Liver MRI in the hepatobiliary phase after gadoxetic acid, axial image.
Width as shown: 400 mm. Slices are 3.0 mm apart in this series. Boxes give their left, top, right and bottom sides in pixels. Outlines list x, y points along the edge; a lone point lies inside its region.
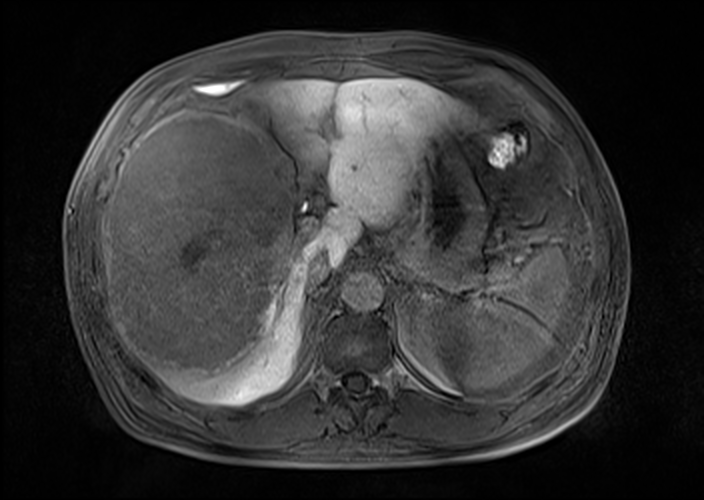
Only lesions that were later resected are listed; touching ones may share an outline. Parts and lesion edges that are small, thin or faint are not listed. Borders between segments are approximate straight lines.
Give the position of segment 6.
Outline (304, 278) (299, 345) (293, 371) (275, 393) (239, 407) (212, 407) (184, 397) (152, 369).
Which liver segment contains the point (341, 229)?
Segment 1.
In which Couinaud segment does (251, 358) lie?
Segment 6.
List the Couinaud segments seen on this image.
Segments 1, 3, 4, 5 and 6.
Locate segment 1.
Outline (334, 208) (339, 208) (359, 220) (361, 229) (357, 237) (345, 250) (337, 265) (330, 263) (327, 249) (318, 249) (311, 256) (311, 261) (304, 261) (304, 248) (320, 233) (328, 212).
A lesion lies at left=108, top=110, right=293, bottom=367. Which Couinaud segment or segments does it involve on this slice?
Segment 5.
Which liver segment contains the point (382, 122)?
Segment 3.
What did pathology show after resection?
Hepatocellular carcinoma.